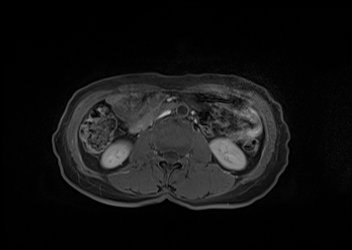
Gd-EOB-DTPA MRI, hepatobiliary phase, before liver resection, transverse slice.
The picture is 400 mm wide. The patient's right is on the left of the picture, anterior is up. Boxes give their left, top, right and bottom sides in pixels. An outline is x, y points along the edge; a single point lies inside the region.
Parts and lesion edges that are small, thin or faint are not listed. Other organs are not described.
Right paraspinal muscle group (erector spinae): outline (148, 165) (152, 169) (156, 167) (158, 168) (163, 174) (163, 180) (155, 190) (139, 192) (122, 189) (110, 178) (112, 175) (123, 172) (125, 170) (131, 170) (139, 166) (142, 169). The left paraspinal muscle group (erector spinae) lies at outline (197, 168) (210, 174) (233, 176) (234, 182) (227, 189) (218, 193) (208, 192) (196, 197) (179, 194) (177, 189) (170, 183) (171, 175) (179, 171) (188, 177) (189, 172).